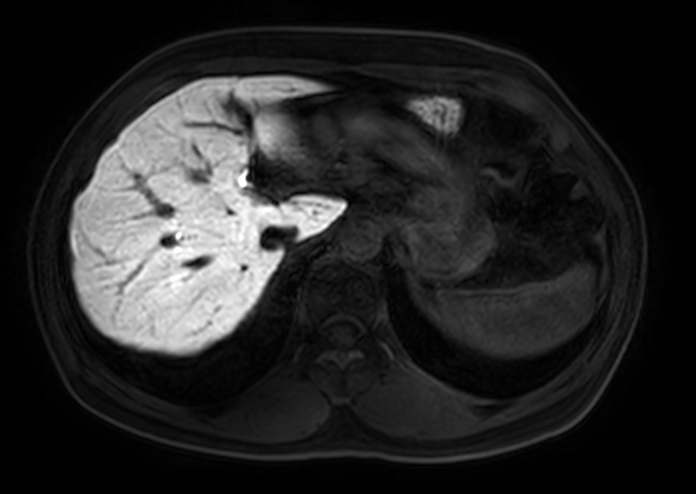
Hepatobiliary-phase MRI of the liver with Gd-EOB-DTPA, axial slice.
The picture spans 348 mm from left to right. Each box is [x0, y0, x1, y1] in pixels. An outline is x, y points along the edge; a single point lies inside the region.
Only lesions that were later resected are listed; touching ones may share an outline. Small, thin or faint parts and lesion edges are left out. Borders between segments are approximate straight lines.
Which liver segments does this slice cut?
Segments 1, 3, 4, 7 and 8.
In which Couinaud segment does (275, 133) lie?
Segment 3.
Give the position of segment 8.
Outline 162,100 241,178 239,183 261,200 259,217 263,231 257,236 261,245 76,297 70,249 72,204 88,191 104,152 122,130.